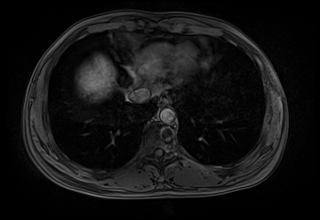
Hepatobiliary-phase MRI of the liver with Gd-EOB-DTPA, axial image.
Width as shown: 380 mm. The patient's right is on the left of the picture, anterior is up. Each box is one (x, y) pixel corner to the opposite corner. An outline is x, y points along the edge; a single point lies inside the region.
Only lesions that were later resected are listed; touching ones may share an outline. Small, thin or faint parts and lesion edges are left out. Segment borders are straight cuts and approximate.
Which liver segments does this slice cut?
Segment VIII.
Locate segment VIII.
Outline 96,56 103,57 111,65 114,71 113,88 108,94 100,97 82,92 78,83 78,74 80,69.
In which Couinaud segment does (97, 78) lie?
Segment VIII.